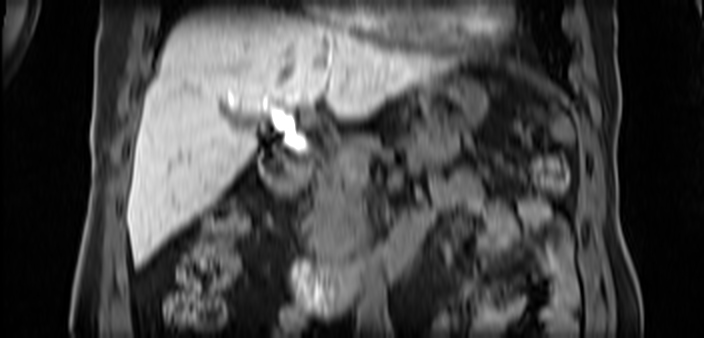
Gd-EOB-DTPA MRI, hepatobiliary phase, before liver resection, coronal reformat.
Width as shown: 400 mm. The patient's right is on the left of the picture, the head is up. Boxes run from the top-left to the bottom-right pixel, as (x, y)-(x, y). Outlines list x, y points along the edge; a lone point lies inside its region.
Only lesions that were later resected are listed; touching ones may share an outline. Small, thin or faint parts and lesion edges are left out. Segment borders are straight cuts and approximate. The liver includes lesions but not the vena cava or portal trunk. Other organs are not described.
{"liver": "outline (186, 11) (275, 11) (293, 21) (310, 21) (345, 48) (384, 53) (387, 58) (424, 58) (433, 69) (443, 72) (391, 94) (369, 120) (355, 120) (352, 126) (339, 126) (324, 99) (319, 120) (311, 120) (308, 126) (265, 126) (231, 183) (173, 231) (152, 258) (135, 268) (128, 202) (142, 107) (168, 33)"}